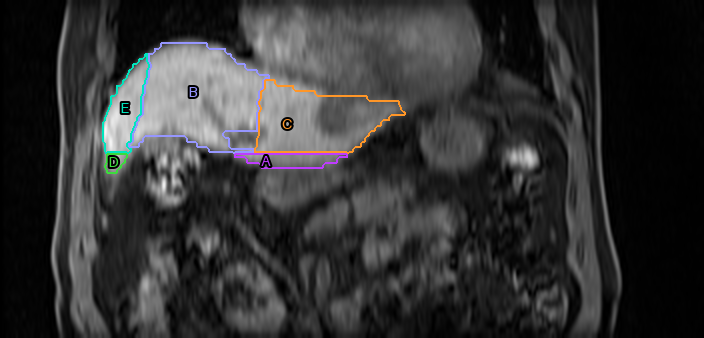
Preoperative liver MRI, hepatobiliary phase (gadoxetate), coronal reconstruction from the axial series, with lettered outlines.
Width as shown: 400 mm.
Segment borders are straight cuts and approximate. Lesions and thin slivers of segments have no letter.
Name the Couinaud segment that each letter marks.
A: segment III (left lateral section, inferior)
B: segment IV (left medial section)
C: segment II (left lateral section, superior)
D: segment V (right anterior section, inferior)
E: segment VIII (right anterior section, superior)